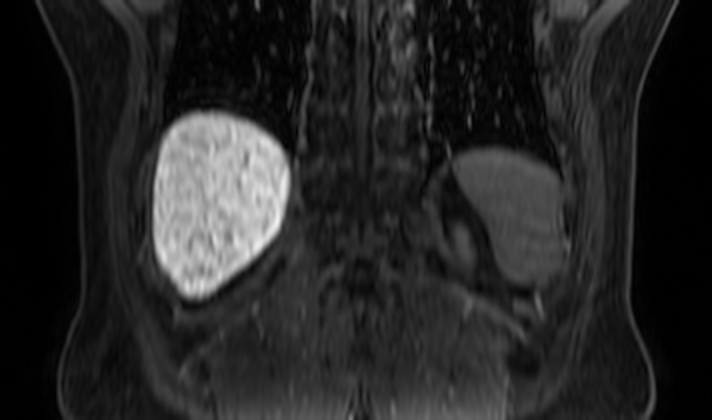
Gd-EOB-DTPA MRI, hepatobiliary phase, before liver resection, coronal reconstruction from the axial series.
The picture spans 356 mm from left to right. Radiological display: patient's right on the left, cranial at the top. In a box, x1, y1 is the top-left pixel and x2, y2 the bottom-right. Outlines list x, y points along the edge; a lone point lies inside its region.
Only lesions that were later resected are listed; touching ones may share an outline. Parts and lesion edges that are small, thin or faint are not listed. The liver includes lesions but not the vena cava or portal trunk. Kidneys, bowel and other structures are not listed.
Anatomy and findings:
- Liver: x1=154 y1=112 x2=287 y2=295
- Spleen: x1=458 y1=152 x2=561 y2=283